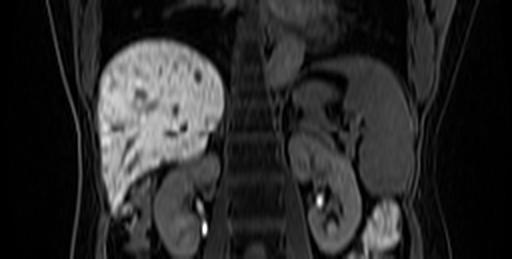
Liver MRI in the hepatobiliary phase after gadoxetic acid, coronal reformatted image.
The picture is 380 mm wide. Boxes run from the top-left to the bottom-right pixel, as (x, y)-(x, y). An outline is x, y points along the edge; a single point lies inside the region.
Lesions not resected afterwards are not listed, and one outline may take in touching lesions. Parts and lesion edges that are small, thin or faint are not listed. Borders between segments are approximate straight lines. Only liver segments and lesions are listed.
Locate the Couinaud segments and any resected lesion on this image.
Couinaud segment V lies at (119, 152). Couinaud segment VI lies at (160, 139). Couinaud segment VII lies at (179, 84). Couinaud segment VIII lies at (120, 98). The focal liver lesion is seen at (112, 123)-(123, 131), located in Couinaud segment V, longest diameter 9 mm here, hypointense relative to the liver.